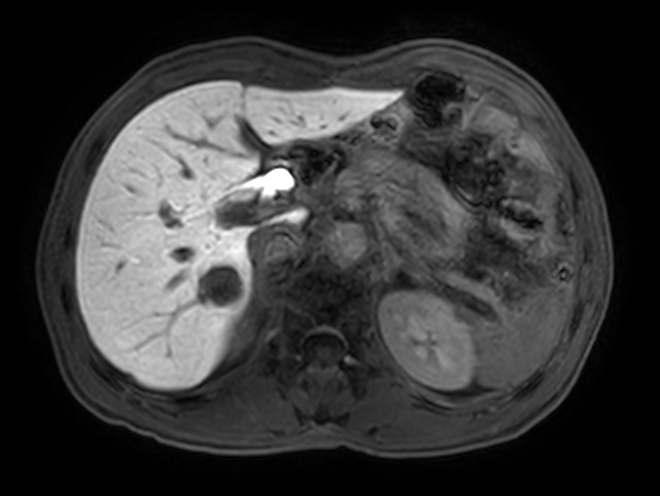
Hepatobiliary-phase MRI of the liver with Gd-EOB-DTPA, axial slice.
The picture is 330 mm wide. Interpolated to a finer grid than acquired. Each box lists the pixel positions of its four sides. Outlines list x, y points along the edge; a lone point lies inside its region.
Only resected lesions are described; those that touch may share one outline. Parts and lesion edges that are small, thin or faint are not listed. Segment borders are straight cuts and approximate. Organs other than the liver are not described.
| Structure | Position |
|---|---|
| segment III (left lateral section, inferior) | (277, 116) |
| segment IV (left medial section) | (199, 126) |
| segment VII (right posterior section, superior) | (165, 319) |
| segment VIII (right anterior section, superior) | (143, 202) |
| hepatic lesion | left=200, top=266, right=243, bottom=307; lying in segment VII; measuring 24 mm on this slice; hypointense relative to the liver |